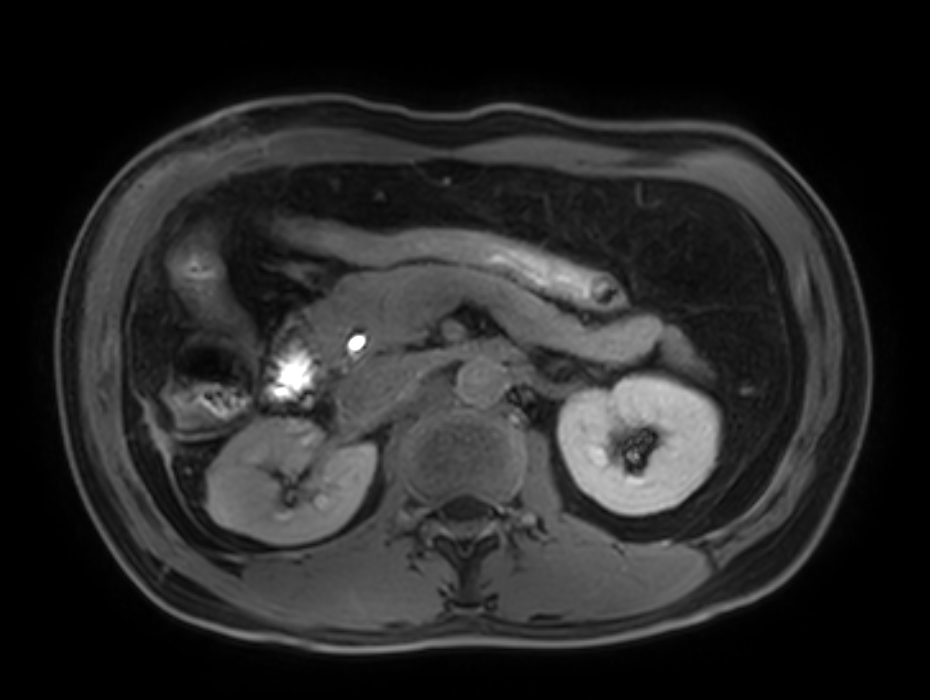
Gd-EOB-DTPA MRI, hepatobiliary phase, before liver resection, axial slice.
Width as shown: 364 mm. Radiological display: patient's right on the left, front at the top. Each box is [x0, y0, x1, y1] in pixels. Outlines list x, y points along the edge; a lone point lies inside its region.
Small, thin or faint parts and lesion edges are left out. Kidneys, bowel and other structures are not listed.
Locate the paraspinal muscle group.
The right paraspinal muscle group is seen at [243, 521, 457, 623]. The left paraspinal muscle group is seen at [480, 519, 704, 619].